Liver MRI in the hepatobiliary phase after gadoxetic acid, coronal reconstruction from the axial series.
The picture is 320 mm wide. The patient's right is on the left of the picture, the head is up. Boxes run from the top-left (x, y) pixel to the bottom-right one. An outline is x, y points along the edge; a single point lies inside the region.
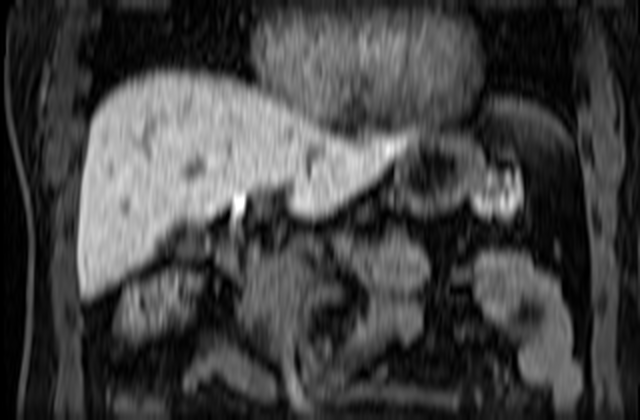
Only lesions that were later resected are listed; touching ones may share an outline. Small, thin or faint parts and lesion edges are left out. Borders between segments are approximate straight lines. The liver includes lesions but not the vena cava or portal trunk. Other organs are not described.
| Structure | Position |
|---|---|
| liver | outline 153,70 228,77 337,140 368,140 371,133 413,138 372,181 322,216 296,215 288,181 284,188 249,188 242,202 227,202 216,216 181,216 142,265 98,293 81,293 80,190 92,120 111,91 |